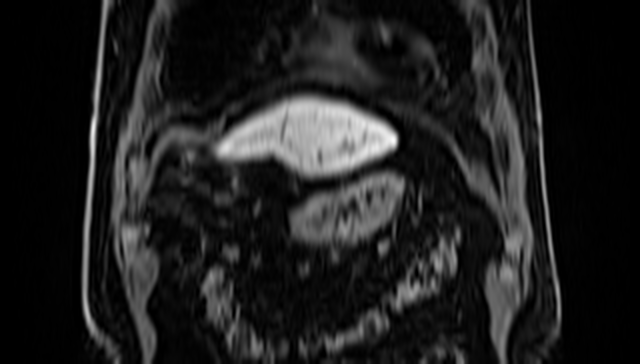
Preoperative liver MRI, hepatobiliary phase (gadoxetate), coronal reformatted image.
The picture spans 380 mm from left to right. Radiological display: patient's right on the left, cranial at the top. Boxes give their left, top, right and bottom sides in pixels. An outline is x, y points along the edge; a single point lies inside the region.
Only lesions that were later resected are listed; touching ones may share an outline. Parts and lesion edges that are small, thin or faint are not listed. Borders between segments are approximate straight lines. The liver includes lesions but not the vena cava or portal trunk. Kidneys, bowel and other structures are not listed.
The liver lies at outline (291, 96) (344, 96) (355, 106) (364, 106) (375, 116) (393, 122) (399, 137) (395, 150) (358, 171) (329, 176) (326, 181) (293, 176) (272, 156) (264, 161) (223, 161) (220, 153) (212, 150) (210, 137) (230, 137) (240, 130) (237, 121) (246, 121) (263, 106) (274, 106).
This slice passes through no resected lesion.